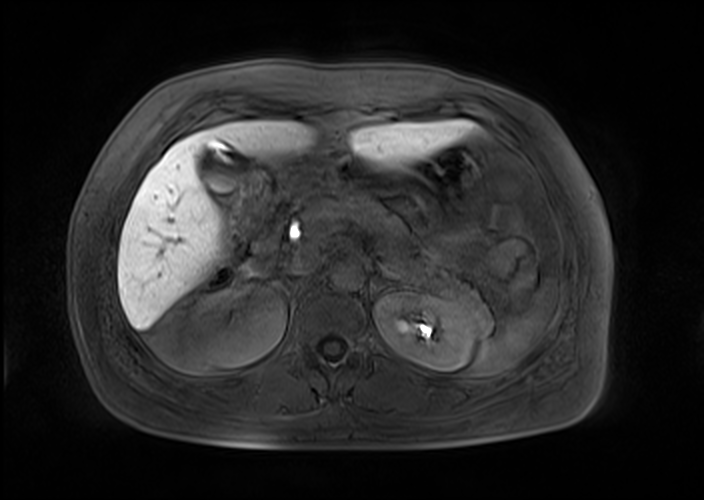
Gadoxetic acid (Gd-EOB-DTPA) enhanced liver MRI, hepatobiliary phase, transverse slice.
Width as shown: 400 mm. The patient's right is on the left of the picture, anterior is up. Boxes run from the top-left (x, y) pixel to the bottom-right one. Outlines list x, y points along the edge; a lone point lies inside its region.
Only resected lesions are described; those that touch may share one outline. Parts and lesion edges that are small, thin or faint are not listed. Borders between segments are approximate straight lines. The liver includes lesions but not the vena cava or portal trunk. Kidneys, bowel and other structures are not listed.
{"liver": "outline 246,122 301,124 309,132 309,143 291,151 250,153 234,149 208,133 191,150 195,181 217,216 217,239 223,246 223,259 203,282 209,291 191,304 189,351 197,369 184,371 172,367 154,353 124,313 118,289 120,228 142,180 174,142 194,132 209,132 216,126 and outline 444,120 475,122 479,133 399,165 376,165 354,153 348,145 348,136 364,126", "spleen": "outline 548,280 555,282 557,286 557,301 551,310 551,317 542,319 536,313 536,300 542,293 544,282", "right paraspinal musculature": "(276, 388)", "left paraspinal musculature": "(388, 390)", "liver lesion": "outline 196,282 207,284 209,291 202,293 189,306 183,322 185,343 197,364 190,367 183,361 174,361 164,355 154,341 154,326 158,318; located in segment VI; 49 mm across on this slice; darker than the surrounding parenchyma"}